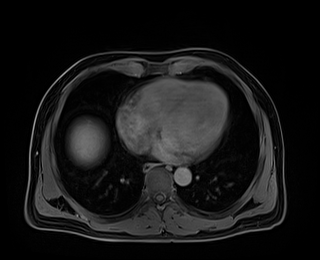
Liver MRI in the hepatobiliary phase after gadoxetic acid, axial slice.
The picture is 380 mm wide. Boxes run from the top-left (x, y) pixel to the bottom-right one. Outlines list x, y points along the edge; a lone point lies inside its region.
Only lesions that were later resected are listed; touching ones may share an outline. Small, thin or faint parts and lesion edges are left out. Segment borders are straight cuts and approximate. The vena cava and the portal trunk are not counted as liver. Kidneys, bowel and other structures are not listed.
{"liver": "outline 82,123 95,125 103,132 107,139 107,145 103,154 93,161 81,160 72,147 72,133 75,128"}